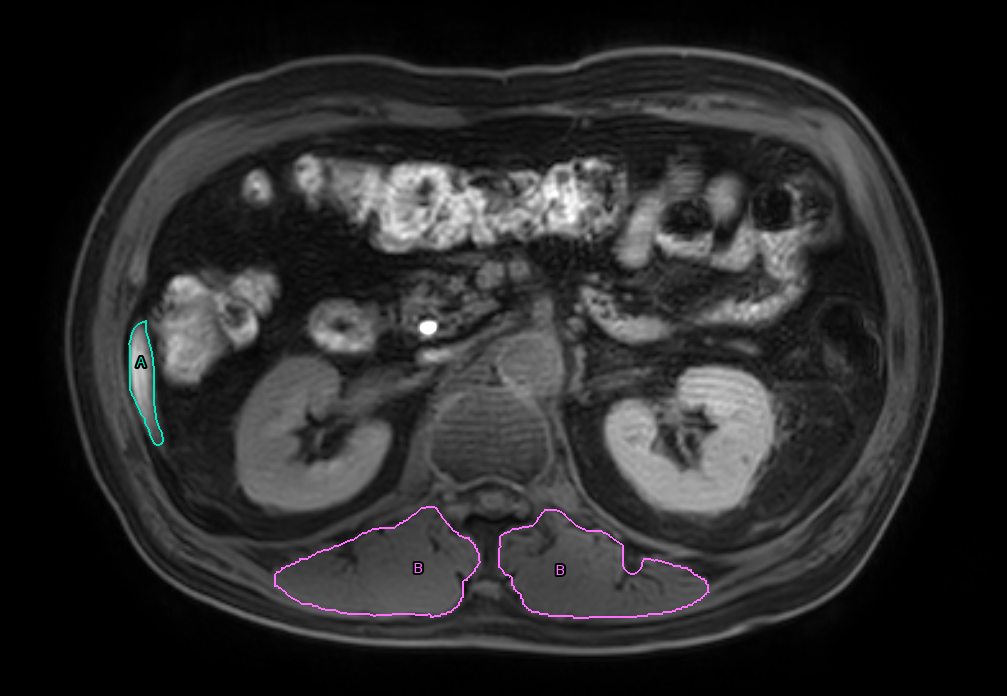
Hepatobiliary-phase MRI of the liver with Gd-EOB-DTPA, axial slice, with regions outlined and lettered.
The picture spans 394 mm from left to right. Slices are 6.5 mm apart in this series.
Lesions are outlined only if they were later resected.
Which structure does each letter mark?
A: liver
B: paraspinal muscle group